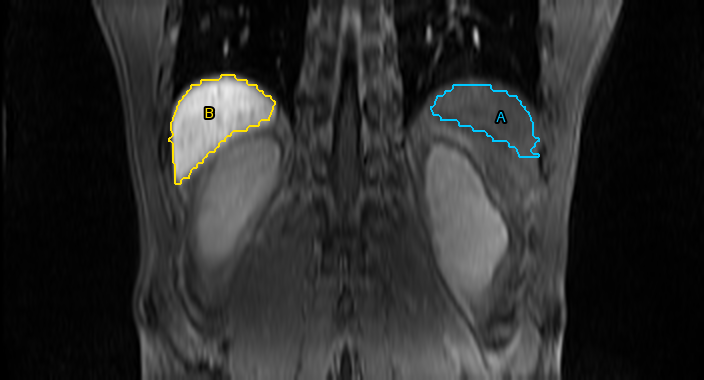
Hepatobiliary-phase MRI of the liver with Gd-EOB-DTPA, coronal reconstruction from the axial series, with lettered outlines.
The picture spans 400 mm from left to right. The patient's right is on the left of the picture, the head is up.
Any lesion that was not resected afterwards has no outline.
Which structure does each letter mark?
A: spleen
B: liver